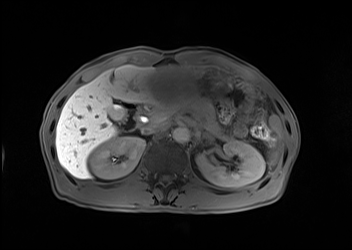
Hepatobiliary-phase MRI of the liver with Gd-EOB-DTPA, axial image.
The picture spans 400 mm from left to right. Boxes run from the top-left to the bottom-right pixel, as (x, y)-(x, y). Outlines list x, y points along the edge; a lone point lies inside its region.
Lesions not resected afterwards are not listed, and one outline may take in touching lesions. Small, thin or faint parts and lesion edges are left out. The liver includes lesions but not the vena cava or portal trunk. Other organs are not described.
The liver is seen at outline (128, 64) (139, 67) (171, 64) (192, 66) (192, 70) (199, 75) (195, 98) (169, 107) (111, 97) (106, 116) (118, 132) (87, 155) (87, 171) (91, 178) (78, 178) (61, 165) (57, 156) (55, 139) (61, 112) (69, 98) (83, 85) (108, 70). Spleen: (269, 115)-(281, 135). Right paraspinal muscle group (erector spinae): (81, 182)-(161, 204). The left paraspinal muscle group (erector spinae) is seen at (168, 185)-(248, 206). The focal liver lesion occupies (146, 65)-(199, 106), measuring 62 mm on this slice, hypointense relative to the liver.